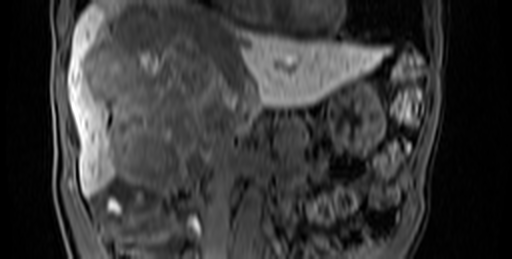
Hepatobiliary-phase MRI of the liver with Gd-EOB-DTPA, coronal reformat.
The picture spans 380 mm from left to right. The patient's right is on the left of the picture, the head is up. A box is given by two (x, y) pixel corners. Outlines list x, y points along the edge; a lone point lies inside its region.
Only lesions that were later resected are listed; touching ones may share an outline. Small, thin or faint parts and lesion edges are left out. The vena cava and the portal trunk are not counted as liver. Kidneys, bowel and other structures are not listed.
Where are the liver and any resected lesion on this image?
Liver: (68, 0)-(393, 197). Hepatic lesion: (84, 0)-(243, 189), measuring 146 mm on this slice, darker than the surrounding parenchyma.